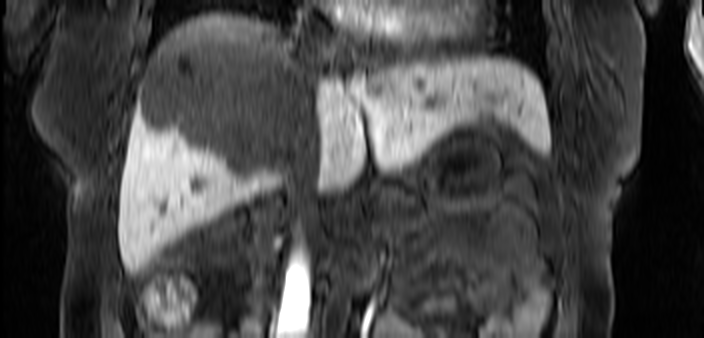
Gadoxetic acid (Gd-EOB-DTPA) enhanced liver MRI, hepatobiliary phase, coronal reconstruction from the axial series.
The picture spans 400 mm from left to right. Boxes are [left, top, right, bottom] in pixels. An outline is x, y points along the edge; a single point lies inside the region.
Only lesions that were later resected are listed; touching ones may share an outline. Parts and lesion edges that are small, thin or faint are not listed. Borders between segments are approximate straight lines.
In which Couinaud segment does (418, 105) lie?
Segment 2.
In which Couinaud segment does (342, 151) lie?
Segment 1.
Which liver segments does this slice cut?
Segments 1, 2, 3, 6 and 7.
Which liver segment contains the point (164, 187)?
Segment 6.
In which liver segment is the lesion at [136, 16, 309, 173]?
Segment 7, partly also segment 6.